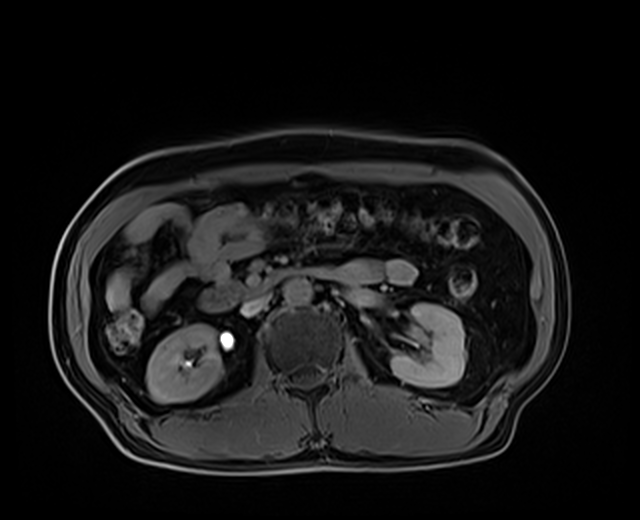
Gadoxetic acid (Gd-EOB-DTPA) enhanced liver MRI, hepatobiliary phase, transverse slice.
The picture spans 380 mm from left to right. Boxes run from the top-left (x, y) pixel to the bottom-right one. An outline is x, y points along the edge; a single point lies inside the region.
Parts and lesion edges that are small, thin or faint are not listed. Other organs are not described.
Right paraspinal musculature: outline 280,398 299,400 309,410 311,427 303,432 295,451 289,455 222,457 192,453 172,447 160,437 160,428 170,418 217,424 251,410 258,402. The left paraspinal musculature lies at outline 348,386 366,392 393,390 418,408 434,412 450,408 467,412 473,418 473,429 461,447 437,453 378,455 330,449 318,431 316,414 326,400.